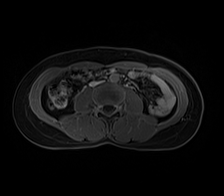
Gd-EOB-DTPA MRI, hepatobiliary phase, before liver resection, transverse slice.
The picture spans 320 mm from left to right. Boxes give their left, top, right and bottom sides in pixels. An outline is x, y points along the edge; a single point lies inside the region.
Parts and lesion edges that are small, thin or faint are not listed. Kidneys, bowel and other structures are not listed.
{"right paraspinal muscle group": "left=61, top=117, right=103, bottom=141", "left paraspinal muscle group": "left=113, top=117, right=155, bottom=142"}